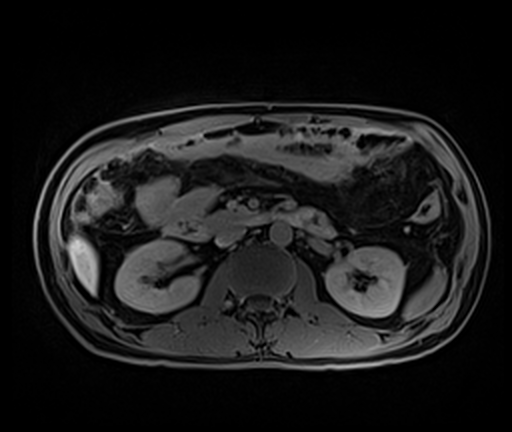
Liver MRI in the hepatobiliary phase after gadoxetic acid, transverse slice.
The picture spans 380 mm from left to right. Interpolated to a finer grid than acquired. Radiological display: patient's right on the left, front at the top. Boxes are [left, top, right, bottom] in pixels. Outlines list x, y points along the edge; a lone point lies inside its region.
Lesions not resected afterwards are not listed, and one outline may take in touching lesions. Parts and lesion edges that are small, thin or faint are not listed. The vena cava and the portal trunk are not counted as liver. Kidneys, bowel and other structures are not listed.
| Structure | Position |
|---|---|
| liver | outline 76,238 83,240 91,248 91,251 95,256 95,263 97,264 97,281 95,282 95,291 93,293 80,281 80,278 74,269 74,264 72,263 70,244 72,243 72,240 75,240 |
| spleen | outline 440,274 445,274 447,276 447,285 445,286 439,301 429,311 426,311 423,315 420,315 417,319 406,319 404,317 404,308 408,305 408,302 420,290 423,290 432,280 435,280 |
| right paraspinal muscle group (erector spinae) | outline 216,320 231,320 234,326 246,322 253,324 253,351 247,355 236,351 235,357 212,357 164,351 150,347 142,341 142,334 156,326 179,326 186,322 197,322 198,326 205,326 |
| left paraspinal muscle group (erector spinae) | outline 288,318 305,320 314,326 337,326 346,334 351,334 354,328 371,330 379,336 379,343 351,355 274,355 270,351 272,344 268,341 266,326 272,322 285,322 |
No resected lesion lies on this slice.